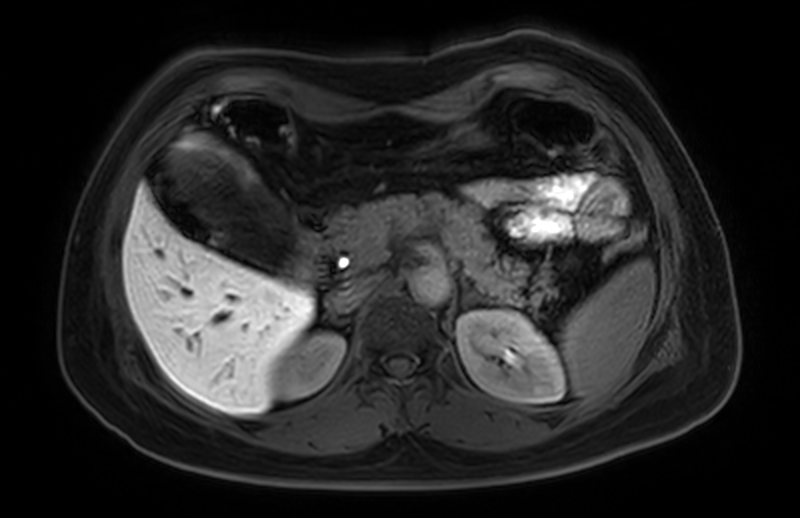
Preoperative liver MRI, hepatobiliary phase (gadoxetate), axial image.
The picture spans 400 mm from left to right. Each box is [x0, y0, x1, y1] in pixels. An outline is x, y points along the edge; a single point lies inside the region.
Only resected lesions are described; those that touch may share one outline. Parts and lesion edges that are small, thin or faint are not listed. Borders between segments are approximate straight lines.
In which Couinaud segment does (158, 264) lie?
Segment V.
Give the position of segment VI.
Outline 306,296 311,302 311,315 273,360 269,370 269,403 253,413 228,413 184,391 156,361 128,301.
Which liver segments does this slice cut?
Segments V and VI.